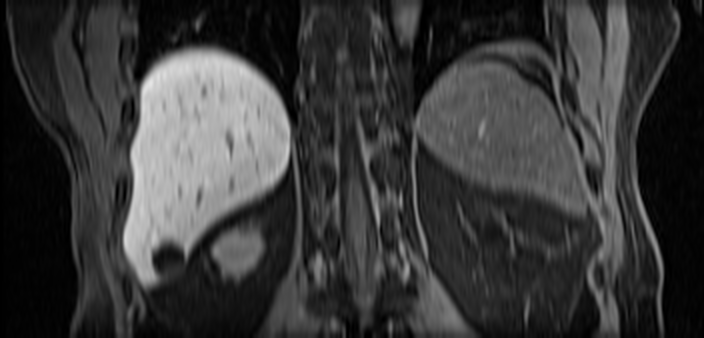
Gadoxetic acid (Gd-EOB-DTPA) enhanced liver MRI, hepatobiliary phase, coronal reformatted image.
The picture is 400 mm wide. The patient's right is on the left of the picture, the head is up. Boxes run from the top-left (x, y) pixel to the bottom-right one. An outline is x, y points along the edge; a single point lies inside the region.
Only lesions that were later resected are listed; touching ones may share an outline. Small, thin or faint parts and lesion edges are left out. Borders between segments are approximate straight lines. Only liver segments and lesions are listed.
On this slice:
- Segment 6: (124, 142) to (291, 289)
- Segment 7: (134, 48) to (289, 142)
This slice passes through no resected lesion.